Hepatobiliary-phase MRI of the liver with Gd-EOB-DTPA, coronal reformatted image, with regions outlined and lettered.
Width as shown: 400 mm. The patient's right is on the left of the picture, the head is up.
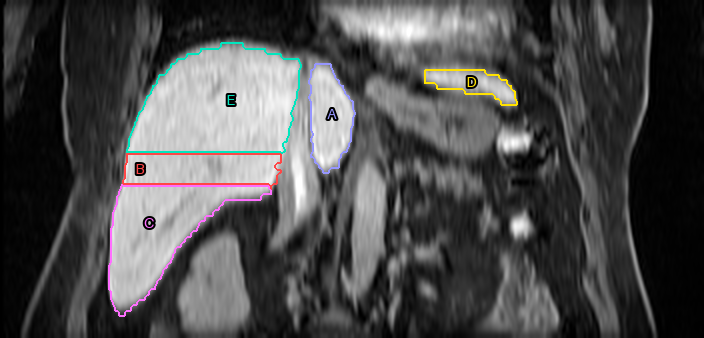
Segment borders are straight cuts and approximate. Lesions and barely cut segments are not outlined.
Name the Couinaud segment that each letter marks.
A: segment I
B: segment V
C: segment VI
D: segment II
E: segment VIII